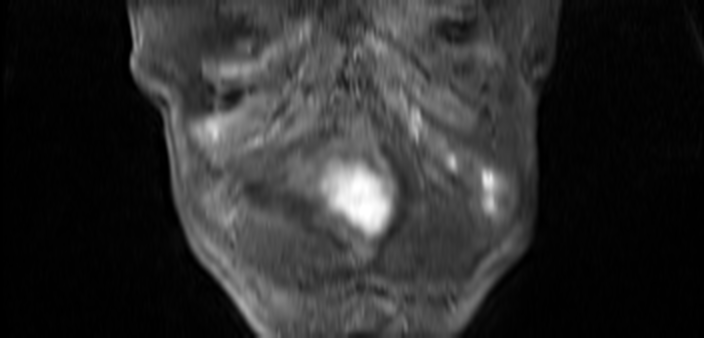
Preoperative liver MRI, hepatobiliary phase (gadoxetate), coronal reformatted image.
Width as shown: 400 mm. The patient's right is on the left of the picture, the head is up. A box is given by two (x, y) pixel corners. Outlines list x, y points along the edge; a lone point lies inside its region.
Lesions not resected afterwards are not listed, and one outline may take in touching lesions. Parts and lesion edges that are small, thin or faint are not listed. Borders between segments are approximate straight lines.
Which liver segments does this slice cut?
Segment III.
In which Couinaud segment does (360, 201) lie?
Segment III.